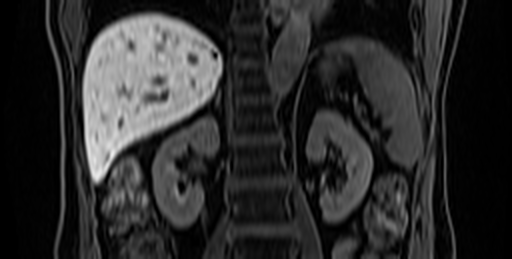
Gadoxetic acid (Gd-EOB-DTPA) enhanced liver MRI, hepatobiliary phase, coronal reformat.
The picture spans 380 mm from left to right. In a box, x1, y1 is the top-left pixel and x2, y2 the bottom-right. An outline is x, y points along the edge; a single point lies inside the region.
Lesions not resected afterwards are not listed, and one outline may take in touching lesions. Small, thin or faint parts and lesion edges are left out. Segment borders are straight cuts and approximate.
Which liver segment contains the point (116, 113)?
Segment VI.
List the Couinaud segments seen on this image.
Segments VI and VII.
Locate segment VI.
Outline 84,81 215,81 215,87 203,104 199,104 181,120 175,120 165,128 157,128 154,133 148,133 146,137 138,137 136,141 124,145 111,159 103,176 95,181 90,172 84,136.